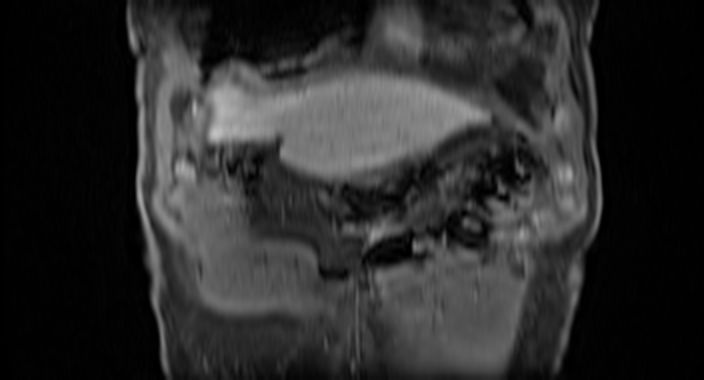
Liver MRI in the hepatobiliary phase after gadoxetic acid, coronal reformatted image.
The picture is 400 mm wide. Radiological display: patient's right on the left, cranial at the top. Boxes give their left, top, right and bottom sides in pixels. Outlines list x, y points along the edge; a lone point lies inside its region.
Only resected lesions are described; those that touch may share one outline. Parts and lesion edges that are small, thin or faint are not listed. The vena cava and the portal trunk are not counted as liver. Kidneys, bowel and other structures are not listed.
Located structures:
- Liver: outline (353, 74) (422, 79) (460, 95) (467, 106) (495, 114) (484, 126) (449, 131) (428, 152) (343, 178) (318, 178) (289, 168) (280, 156) (280, 136) (275, 141) (210, 141) (208, 101) (217, 79) (232, 79) (245, 100) (270, 100) (318, 90) (327, 79)
No lesion that was later resected is cut by this slice.